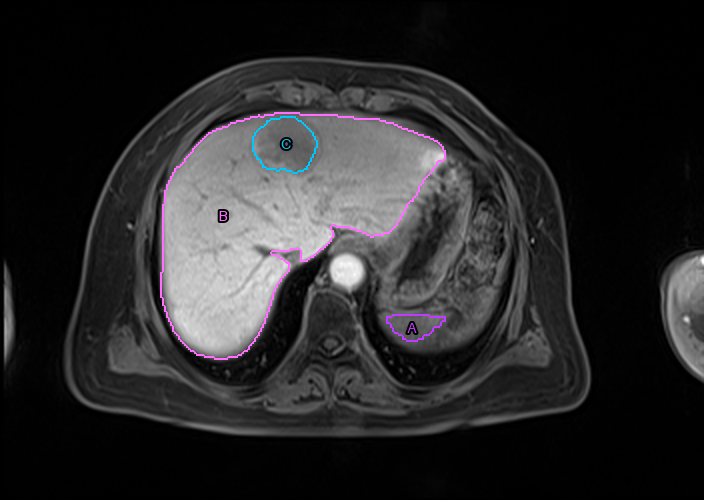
Gd-EOB-DTPA MRI, hepatobiliary phase, before liver resection, axial slice, with regions outlined and lettered.
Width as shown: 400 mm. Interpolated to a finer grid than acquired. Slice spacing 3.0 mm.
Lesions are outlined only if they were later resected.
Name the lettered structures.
A: spleen
B: liver
C: liver lesion (later resected)